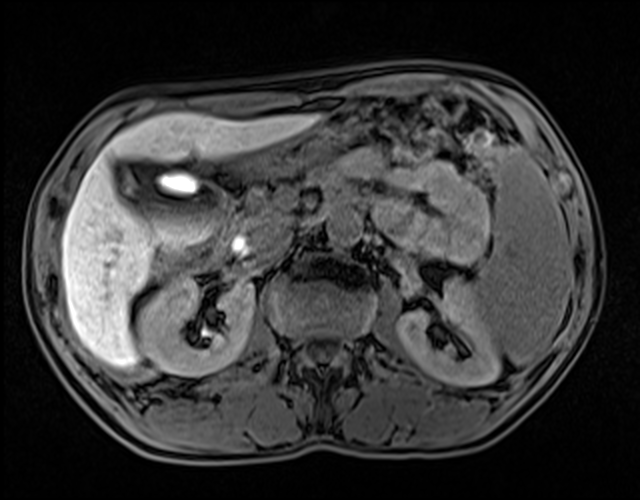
Gadoxetic acid (Gd-EOB-DTPA) enhanced liver MRI, hepatobiliary phase, axial image.
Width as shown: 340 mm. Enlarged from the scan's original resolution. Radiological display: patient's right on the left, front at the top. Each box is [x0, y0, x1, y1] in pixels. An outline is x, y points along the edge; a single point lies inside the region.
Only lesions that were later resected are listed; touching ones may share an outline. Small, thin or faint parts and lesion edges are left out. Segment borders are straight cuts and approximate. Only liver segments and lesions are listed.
Segment III (left lateral section, inferior) occupies outline 304,114 323,114 325,117 299,133 261,147 219,157 208,157 198,149 202,118 259,120. Segment IV (left medial section) lies at outline 166,114 193,114 201,118 197,147 179,159 104,155 118,134. Segment V (right anterior section, inferior): outline 102,154 107,156 115,199 151,232 153,251 149,257 64,259 68,214 88,170. Segment VI (right posterior section, inferior) occupies outline 66,258 149,258 147,277 127,302 127,333 135,350 133,363 116,365 102,359 78,335 66,297.
No resected lesion lies on this slice.